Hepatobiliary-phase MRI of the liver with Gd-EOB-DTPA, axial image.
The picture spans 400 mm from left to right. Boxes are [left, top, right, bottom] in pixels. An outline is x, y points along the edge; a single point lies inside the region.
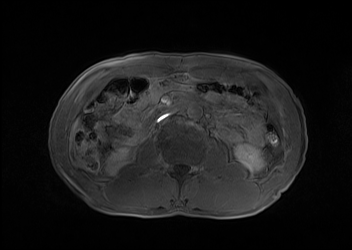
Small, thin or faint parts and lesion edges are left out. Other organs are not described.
{"right paraspinal muscle group": "[104, 177, 177, 207]", "left paraspinal muscle group": "[181, 179, 257, 211]"}